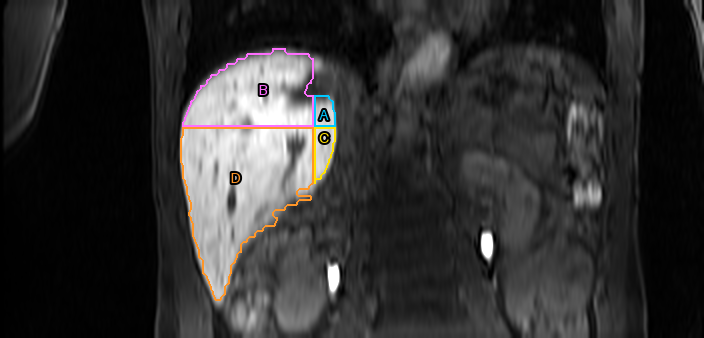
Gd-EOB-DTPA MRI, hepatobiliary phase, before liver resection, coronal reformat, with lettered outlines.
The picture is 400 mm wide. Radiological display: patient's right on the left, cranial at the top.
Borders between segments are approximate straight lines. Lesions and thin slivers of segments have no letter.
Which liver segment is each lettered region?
A: segment VII
B: segment VIII
C: segment VI
D: segment V